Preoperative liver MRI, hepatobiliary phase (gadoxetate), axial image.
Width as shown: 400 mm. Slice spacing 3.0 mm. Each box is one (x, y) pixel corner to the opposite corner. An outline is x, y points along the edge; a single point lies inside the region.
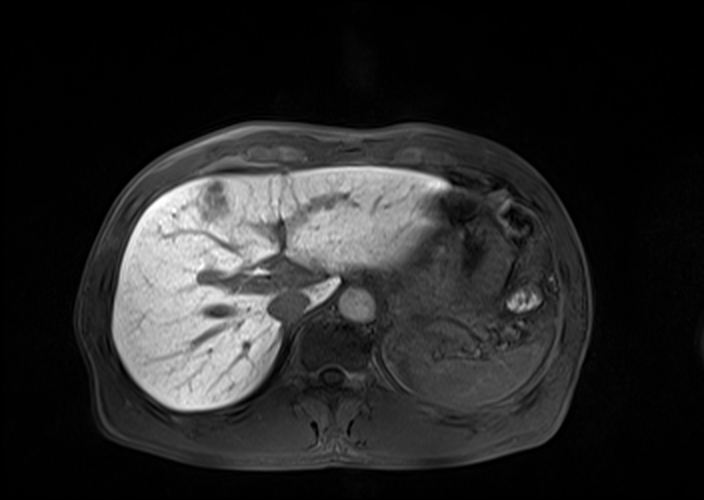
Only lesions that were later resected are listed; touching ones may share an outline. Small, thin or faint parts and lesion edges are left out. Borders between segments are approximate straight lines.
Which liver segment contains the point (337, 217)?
Segment 3.
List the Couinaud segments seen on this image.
Segments 1, 3, 4, 7 and 8.
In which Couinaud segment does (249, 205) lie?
Segment 4.
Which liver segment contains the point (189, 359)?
Segment 7.
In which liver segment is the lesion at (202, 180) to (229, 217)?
Segment 4.
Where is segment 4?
Outline 238,174 283,176 285,211 283,217 278,217 269,228 277,249 261,259 186,185 202,178.